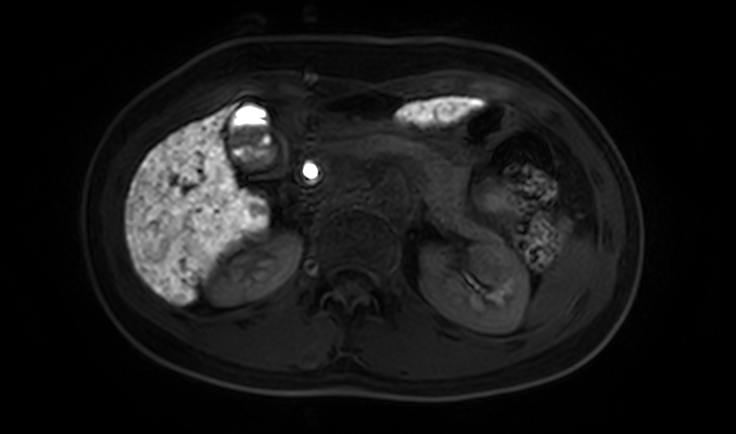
Gd-EOB-DTPA MRI, hepatobiliary phase, before liver resection, axial image.
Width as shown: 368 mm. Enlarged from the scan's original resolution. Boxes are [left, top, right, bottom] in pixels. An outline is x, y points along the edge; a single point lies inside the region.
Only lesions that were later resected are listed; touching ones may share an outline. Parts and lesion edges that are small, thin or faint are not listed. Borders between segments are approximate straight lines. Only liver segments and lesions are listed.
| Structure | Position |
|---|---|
| Couinaud segment III | outline 432,98 443,98 444,100 448,98 475,100 483,107 476,107 468,111 463,117 447,125 416,125 405,119 394,117 404,106 412,102 431,100 |
| Couinaud segment V | outline 222,110 229,114 223,128 223,149 229,169 248,192 261,198 265,206 265,211 259,212 261,225 126,243 124,206 132,178 144,158 192,122 |
| Couinaud segment VI | outline 248,226 261,227 257,233 242,235 211,262 211,267 193,282 193,299 185,307 176,307 164,301 144,285 126,247 126,244 |